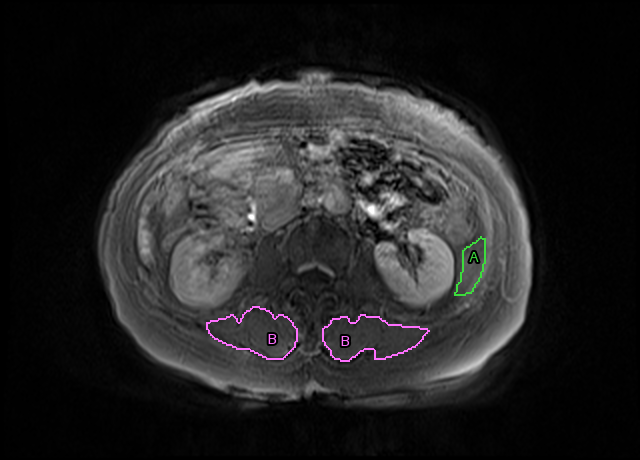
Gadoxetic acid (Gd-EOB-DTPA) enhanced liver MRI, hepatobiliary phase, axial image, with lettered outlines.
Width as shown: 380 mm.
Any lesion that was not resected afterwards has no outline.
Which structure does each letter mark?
A: spleen
B: back muscle group (paraspinal)